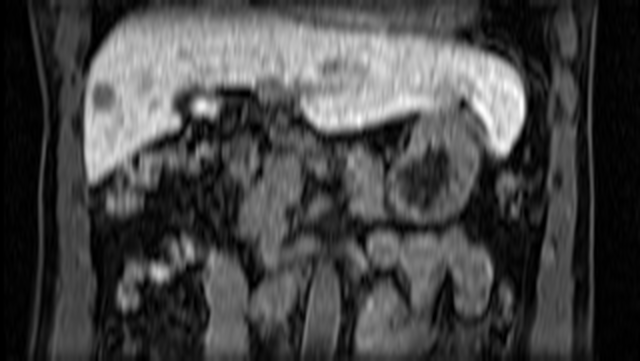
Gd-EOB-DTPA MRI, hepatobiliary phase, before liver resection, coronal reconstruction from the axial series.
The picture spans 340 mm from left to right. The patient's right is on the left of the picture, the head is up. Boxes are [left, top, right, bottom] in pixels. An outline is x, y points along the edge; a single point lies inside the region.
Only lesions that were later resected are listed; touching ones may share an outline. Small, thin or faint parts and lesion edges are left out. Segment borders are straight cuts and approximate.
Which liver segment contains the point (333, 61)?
Segment II.
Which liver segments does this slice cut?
Segments II, III, IV, V and VIII.
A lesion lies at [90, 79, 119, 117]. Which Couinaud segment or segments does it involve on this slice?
Segment VIII.
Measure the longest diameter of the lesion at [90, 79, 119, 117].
About 23 mm.
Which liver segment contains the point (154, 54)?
Segment VIII.